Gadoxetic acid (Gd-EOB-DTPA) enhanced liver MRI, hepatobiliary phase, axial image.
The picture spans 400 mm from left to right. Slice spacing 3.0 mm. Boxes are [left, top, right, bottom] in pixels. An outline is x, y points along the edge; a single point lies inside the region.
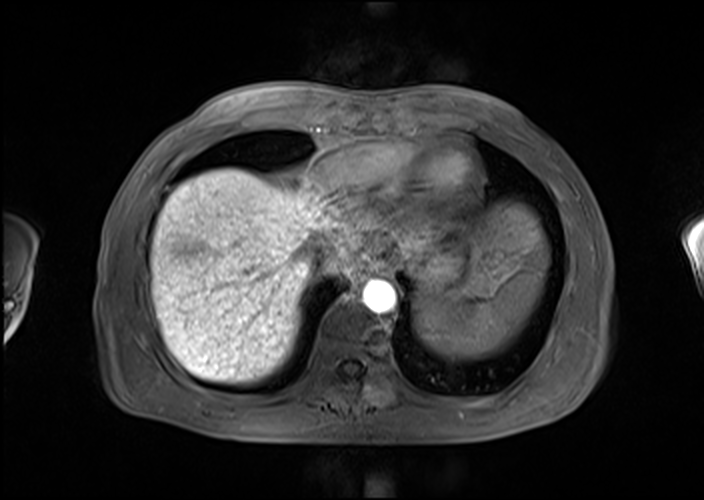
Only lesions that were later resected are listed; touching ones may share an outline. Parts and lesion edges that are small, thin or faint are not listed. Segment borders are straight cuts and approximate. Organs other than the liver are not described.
Segment 4 occupies outline 214,170 241,170 282,192 309,194 319,206 321,227 312,229 305,239 300,239 194,179. Segment 7 lies at outline 300,262 307,271 297,298 297,329 285,357 267,373 245,381 206,379 192,373 168,347 158,316. Segment 8: outline 188,180 201,182 299,238 301,243 295,250 295,259 299,263 158,315 152,293 152,248 156,226 168,198. The lesion is seen at outline 184,236 201,236 207,240 213,250 209,261 198,263 197,267 188,267 183,261 176,259 170,253 172,244 174,240, located in segment 8, longest diameter 25 mm here, hypointense relative to the liver.